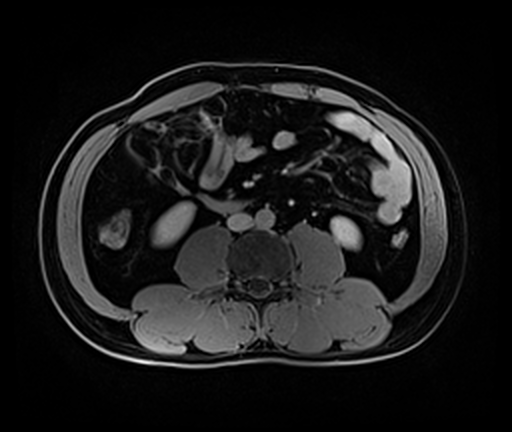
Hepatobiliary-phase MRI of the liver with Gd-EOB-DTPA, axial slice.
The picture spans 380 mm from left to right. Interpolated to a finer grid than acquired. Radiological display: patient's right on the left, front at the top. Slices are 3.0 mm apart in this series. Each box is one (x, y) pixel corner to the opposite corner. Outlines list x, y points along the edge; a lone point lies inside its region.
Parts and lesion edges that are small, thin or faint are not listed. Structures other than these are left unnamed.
The right paraspinal muscle group (erector spinae) occupies outline 176,302 241,304 249,310 247,327 253,330 253,337 249,343 242,343 239,351 202,351 193,339 183,342 181,353 158,353 142,345 134,335 136,320 152,310. Left paraspinal muscle group (erector spinae): outline 302,292 320,302 331,300 381,310 391,322 391,329 369,349 342,349 340,340 334,339 323,351 294,351 272,339 274,326 270,323 270,314 274,308 291,302.